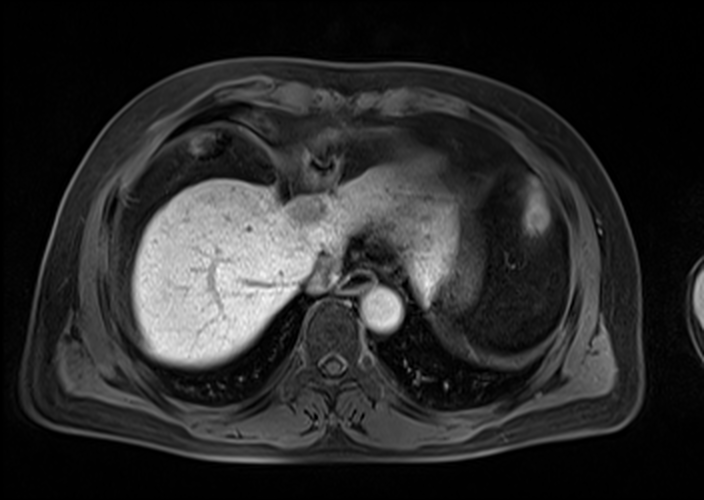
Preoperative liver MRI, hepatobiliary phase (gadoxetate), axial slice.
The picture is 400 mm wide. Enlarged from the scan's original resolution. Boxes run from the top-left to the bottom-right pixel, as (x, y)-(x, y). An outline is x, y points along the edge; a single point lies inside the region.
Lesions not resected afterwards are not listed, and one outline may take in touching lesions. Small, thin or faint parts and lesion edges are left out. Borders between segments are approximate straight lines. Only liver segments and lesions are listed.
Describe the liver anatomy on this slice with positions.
Segment II: (366, 200) and (435, 246). Segment IV is seen at (294, 219). Segment VII: (182, 323). Segment VIII lies at (213, 233). The hepatic lesion occupies (288, 194)-(327, 223), in segments II and IV, measuring 23 mm on this slice, hypointense relative to the liver.